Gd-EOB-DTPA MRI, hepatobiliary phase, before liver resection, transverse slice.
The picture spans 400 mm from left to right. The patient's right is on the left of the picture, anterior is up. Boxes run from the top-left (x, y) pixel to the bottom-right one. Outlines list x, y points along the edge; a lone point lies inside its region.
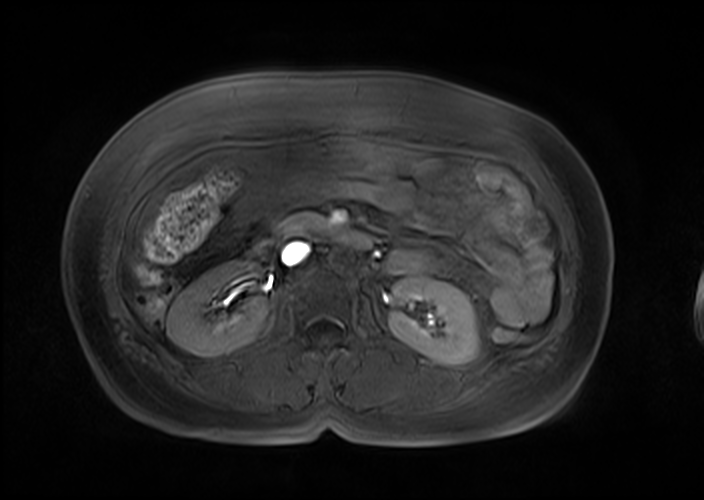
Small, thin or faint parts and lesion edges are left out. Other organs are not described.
The right paraspinal muscle group (erector spinae) is seen at (260, 384). Left paraspinal muscle group (erector spinae): (377, 380).